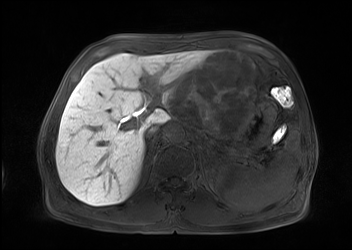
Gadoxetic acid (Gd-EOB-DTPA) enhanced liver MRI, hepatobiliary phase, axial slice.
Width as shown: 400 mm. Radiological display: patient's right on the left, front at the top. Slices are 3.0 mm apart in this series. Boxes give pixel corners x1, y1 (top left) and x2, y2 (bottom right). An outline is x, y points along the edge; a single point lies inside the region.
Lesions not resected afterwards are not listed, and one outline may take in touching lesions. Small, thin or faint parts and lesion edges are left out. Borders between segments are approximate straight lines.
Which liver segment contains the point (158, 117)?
Segment I.
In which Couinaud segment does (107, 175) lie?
Segment VII.
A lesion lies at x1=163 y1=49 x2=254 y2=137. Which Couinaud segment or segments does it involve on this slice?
Segment II.
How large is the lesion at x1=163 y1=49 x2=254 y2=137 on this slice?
About 114 mm.
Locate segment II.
x1=143 y1=49 x2=256 y2=137.
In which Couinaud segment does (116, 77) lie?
Segment IV.
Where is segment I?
x1=145 y1=108 x2=169 y2=125.
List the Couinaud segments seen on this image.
Segments I, II, IV, VII and VIII.
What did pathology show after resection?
Hepatocellular carcinoma.